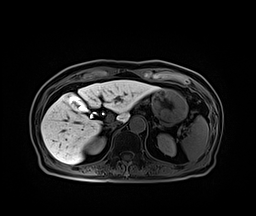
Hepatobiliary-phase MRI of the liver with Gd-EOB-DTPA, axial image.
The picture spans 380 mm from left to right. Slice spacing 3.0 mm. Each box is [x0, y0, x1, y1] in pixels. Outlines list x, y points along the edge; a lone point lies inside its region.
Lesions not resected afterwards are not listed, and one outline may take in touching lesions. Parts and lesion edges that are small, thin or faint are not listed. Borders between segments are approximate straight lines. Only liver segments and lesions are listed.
Segment I (caudate lobe): (124, 117). Segment III (left lateral section, inferior) is seen at (120, 95). Segment IV (left medial section): (91, 93). Segment V (right anterior section, inferior) lies at (61, 113). Segment VI (right posterior section, inferior) is seen at (65, 143).
This slice passes through no resected lesion.